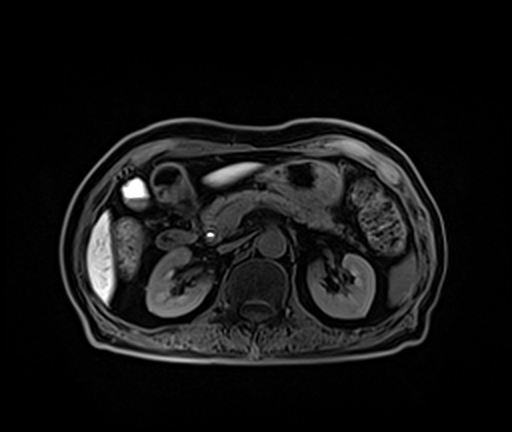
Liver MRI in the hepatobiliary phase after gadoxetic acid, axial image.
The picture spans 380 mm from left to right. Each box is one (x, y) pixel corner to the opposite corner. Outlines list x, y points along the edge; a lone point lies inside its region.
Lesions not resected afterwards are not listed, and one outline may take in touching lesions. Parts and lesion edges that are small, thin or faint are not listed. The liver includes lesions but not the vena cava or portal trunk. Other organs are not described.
The liver occupies box (88, 214) to (113, 301) and outline 244,162 251,162 252,164 255,164 255,167 245,173 242,173 241,175 238,175 237,177 234,177 233,179 230,179 229,181 226,181 225,183 210,183 206,179 216,170 221,170 226,166 233,166 234,164 243,164. The spleen lies at (390, 254) to (415, 303). Right paraspinal muscle group: (154, 320) to (249, 351). Left paraspinal muscle group: (264, 320) to (357, 351).
No lesion that was later resected is cut by this slice.